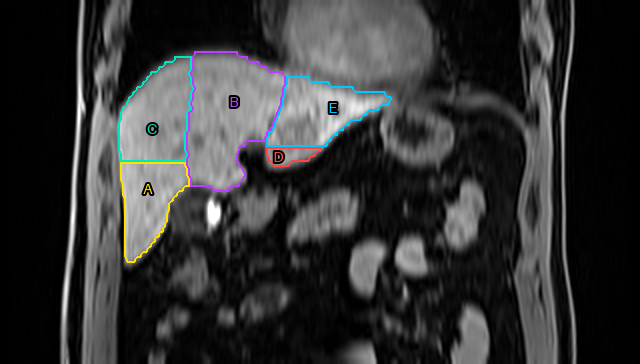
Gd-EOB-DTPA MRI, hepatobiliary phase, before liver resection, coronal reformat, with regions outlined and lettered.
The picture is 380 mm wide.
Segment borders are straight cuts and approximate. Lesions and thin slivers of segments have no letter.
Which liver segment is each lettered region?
A: segment V
B: segment IV
C: segment VIII
D: segment III
E: segment II